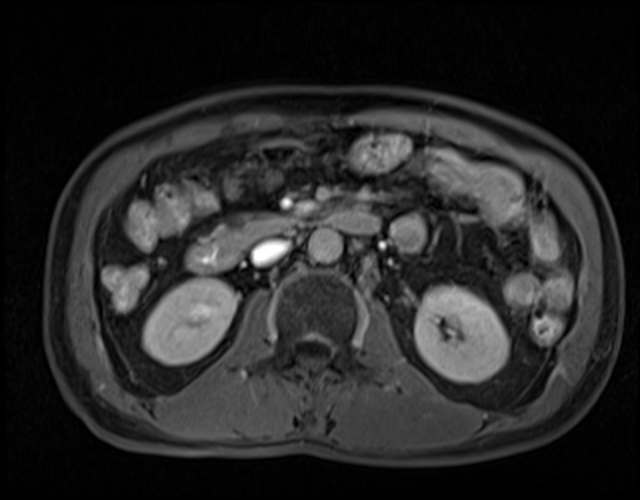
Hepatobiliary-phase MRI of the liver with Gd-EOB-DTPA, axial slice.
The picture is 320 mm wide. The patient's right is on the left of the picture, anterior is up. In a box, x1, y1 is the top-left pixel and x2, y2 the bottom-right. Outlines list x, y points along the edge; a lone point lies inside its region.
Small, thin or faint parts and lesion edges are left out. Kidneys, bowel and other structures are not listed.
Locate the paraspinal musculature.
Right paraspinal musculature: outline 236,372 278,384 291,382 301,390 305,409 295,420 291,433 279,439 200,437 170,429 158,421 160,398 181,396. The left paraspinal musculature is seen at outline 364,382 417,392 471,410 479,425 465,437 439,445 358,447 340,443 330,435 334,420 322,409 322,398 332,386 349,388.